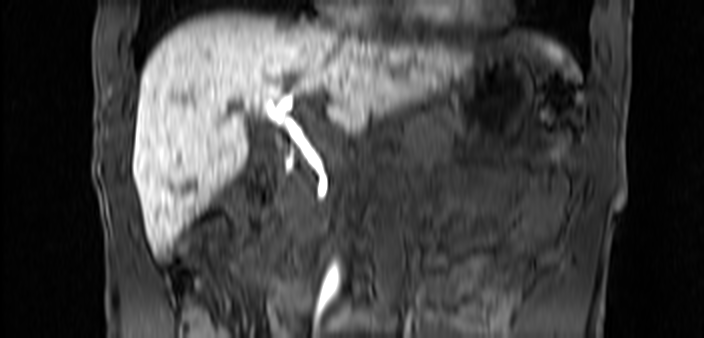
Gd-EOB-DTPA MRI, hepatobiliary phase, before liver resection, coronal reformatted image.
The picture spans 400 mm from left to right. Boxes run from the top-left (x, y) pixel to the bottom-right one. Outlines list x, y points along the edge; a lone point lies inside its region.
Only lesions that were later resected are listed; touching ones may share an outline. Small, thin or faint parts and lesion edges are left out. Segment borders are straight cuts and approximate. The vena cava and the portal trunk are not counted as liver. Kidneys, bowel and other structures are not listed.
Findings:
- Liver: outline 210,11 255,11 280,26 334,26 363,42 416,42 419,48 442,42 445,48 472,53 473,67 440,94 417,99 402,115 369,115 367,130 358,136 331,126 326,115 249,115 241,172 191,217 169,257 155,258 130,172 140,70 171,26
This slice passes through no resected lesion.